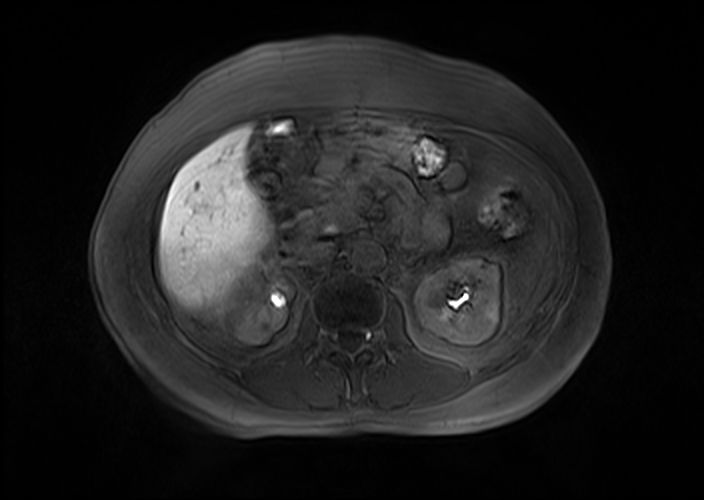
Liver MRI in the hepatobiliary phase after gadoxetic acid, axial slice.
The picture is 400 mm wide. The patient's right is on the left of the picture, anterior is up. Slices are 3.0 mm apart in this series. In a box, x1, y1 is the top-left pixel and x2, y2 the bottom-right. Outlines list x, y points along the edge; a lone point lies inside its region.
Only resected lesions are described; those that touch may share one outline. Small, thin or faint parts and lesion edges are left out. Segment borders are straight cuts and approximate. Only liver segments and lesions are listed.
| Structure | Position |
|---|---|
| segment V | outline 238,128 249,130 241,156 241,177 269,226 269,237 263,245 160,215 176,172 212,142 |
| segment VI | outline 160,216 261,246 261,249 231,276 213,299 201,305 190,305 174,297 164,283 158,263 |